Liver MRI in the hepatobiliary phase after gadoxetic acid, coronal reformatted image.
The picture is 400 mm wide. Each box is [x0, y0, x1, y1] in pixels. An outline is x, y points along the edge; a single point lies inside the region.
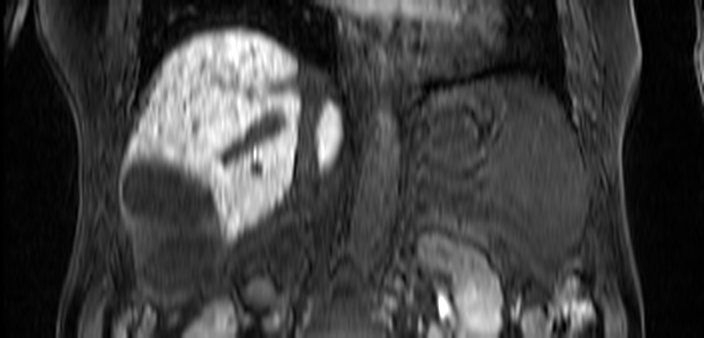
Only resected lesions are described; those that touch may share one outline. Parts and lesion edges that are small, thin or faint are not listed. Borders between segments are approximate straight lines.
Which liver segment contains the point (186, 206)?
Segment VI.
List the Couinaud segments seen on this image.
Segments I, VI, VII and VIII.
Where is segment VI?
Outline 169,147 293,148 291,183 283,199 259,217 258,226 239,233 221,278 214,284 203,284 190,300 131,300 130,291 140,286 132,228 120,204 120,175 130,148.
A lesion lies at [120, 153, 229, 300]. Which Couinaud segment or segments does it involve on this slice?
Segment VI.
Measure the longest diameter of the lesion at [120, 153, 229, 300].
About 89 mm.
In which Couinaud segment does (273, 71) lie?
Segment VII.
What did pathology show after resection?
Hepatocellular carcinoma.